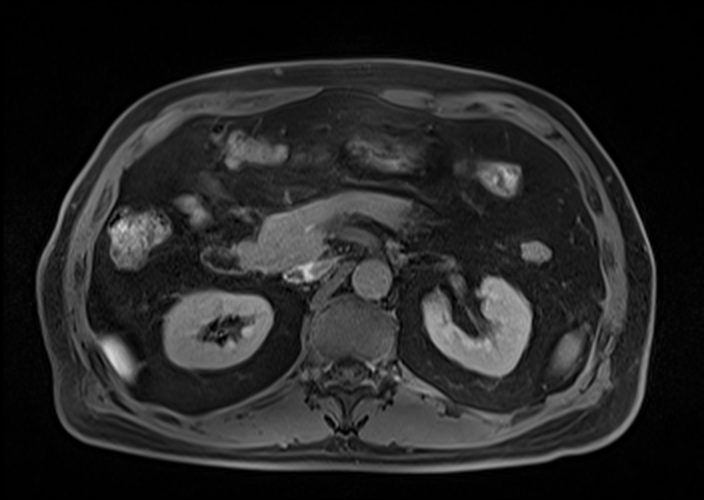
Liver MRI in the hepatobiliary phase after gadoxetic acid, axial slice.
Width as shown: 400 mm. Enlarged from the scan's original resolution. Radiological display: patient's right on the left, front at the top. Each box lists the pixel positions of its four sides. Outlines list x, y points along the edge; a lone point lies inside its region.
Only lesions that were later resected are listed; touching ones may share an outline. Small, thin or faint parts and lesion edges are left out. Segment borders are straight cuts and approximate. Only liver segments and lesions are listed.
Findings:
- Segment VI: left=102, top=336, right=133, bottom=379
No resected lesion lies on this slice.